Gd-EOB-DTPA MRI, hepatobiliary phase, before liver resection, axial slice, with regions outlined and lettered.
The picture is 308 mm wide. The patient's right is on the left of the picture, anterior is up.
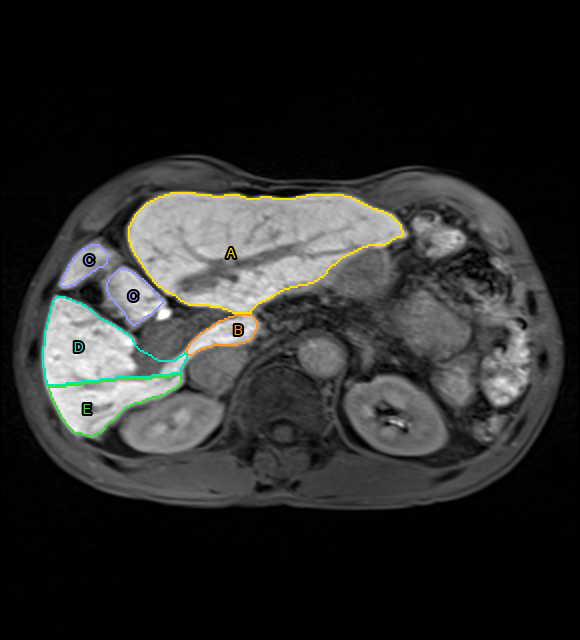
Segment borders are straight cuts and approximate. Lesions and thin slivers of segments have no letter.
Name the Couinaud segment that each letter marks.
A: S3
B: S1
C: S4
D: S5
E: S6